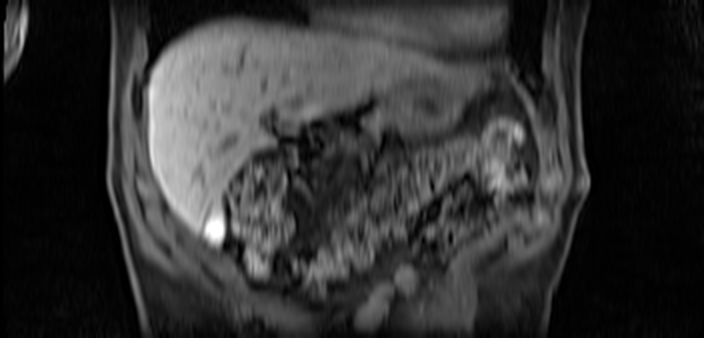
Hepatobiliary-phase MRI of the liver with Gd-EOB-DTPA, coronal reformatted image.
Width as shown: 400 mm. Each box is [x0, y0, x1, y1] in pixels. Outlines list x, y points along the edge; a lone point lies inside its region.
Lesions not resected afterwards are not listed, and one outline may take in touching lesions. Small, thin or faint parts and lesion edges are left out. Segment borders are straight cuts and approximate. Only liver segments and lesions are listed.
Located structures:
- S2: (345, 69)
- S3: (302, 112)
- S4: (237, 79)
- S5: (166, 137)
- S8: (165, 105)